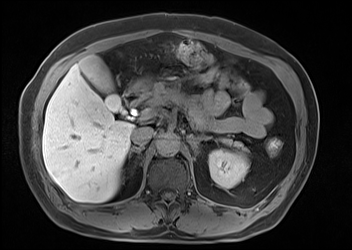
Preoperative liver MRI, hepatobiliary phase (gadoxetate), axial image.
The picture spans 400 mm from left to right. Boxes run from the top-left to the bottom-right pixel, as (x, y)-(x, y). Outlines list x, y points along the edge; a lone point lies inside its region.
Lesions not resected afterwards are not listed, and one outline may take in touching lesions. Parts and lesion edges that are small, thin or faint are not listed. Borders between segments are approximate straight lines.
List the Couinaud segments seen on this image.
Segments 5 and 6.
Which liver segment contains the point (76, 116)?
Segment 5.
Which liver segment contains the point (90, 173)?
Segment 6.